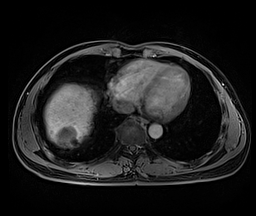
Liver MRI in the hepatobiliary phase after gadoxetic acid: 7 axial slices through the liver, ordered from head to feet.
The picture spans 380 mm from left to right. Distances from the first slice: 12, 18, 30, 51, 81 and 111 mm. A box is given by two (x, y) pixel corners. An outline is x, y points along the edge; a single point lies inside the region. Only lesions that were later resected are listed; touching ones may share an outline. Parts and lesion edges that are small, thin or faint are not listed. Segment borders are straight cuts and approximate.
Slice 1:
Seen here: segments IV, VII and VIII. Liver lesion 1 at (56, 126)-(78, 147), located in segment VII, measuring 36 mm on this slice, hypointense relative to the liver. Liver lesion 2 at (49, 130)-(53, 133), in segment VIII, 7 mm across on this slice, darker than the surrounding parenchyma.
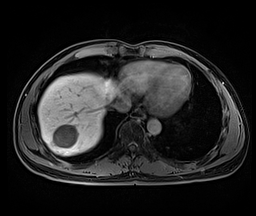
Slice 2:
Seen here: segments II, IV, VII and VIII. Liver lesion 1 at (53, 124)-(78, 147), in segment VII, 42 mm across on this slice, hypointense to the surrounding liver.
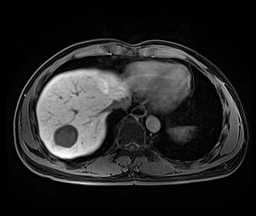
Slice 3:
Seen here: segments II, IV, VII and VIII. Liver lesion 1 at (53, 125)-(77, 147), lying in segment VII, 40 mm across on this slice, hypointense to the surrounding liver.
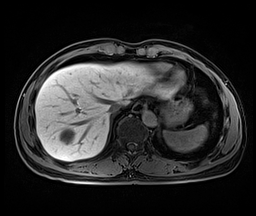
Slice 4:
Seen here: segments I, II, IV, VII and VIII. Liver lesion 1 at (59, 128)-(75, 144), lying in segment VII, 27 mm across on this slice, hypointense relative to the liver.
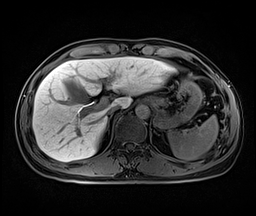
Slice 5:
Seen here: segments I, III, IV, V and VI.
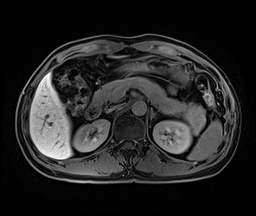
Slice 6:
Seen here: segments V and VI.
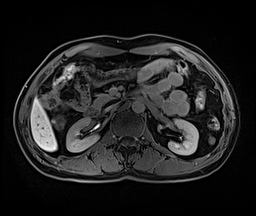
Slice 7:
Seen here: the liver.
Summary: liver lesion 1 in segment VII, up to 42 mm across; liver lesion 2 in segment VIII, up to 7 mm across; later resected.